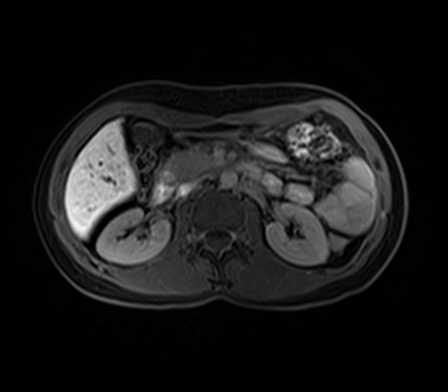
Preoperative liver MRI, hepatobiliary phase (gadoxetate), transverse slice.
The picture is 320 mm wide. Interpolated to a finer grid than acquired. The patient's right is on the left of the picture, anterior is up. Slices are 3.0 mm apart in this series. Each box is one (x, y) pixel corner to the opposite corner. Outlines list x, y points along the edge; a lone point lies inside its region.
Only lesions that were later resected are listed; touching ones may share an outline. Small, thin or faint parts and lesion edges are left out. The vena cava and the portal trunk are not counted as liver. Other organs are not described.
{"liver": "(66, 122) to (133, 235)", "right back muscle group (paraspinal)": "(116, 256) to (215, 293)", "left back muscle group (paraspinal)": "(226, 252) to (323, 295)"}